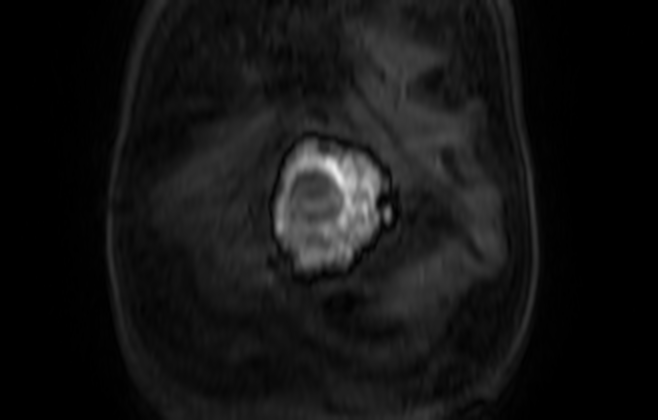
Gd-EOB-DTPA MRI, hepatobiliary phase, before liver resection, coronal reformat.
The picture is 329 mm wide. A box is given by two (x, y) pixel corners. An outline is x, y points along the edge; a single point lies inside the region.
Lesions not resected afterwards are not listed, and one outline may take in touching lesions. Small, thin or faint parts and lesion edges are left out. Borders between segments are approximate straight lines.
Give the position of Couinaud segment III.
Outline (286, 180) (374, 180) (385, 185) (391, 214) (381, 215) (375, 230) (349, 249) (360, 255) (336, 267) (297, 267) (304, 249) (291, 247) (274, 230) (278, 185).
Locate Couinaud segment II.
Outline (301, 148) (322, 148) (331, 156) (366, 156) (379, 161) (371, 170) (381, 174) (371, 179) (285, 179) (284, 165).
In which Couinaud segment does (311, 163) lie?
Couinaud segment II.
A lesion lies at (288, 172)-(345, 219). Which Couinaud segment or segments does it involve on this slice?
Couinaud segment III.
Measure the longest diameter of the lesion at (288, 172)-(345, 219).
About 31 mm.
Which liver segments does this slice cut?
Couinaud segments II and III.